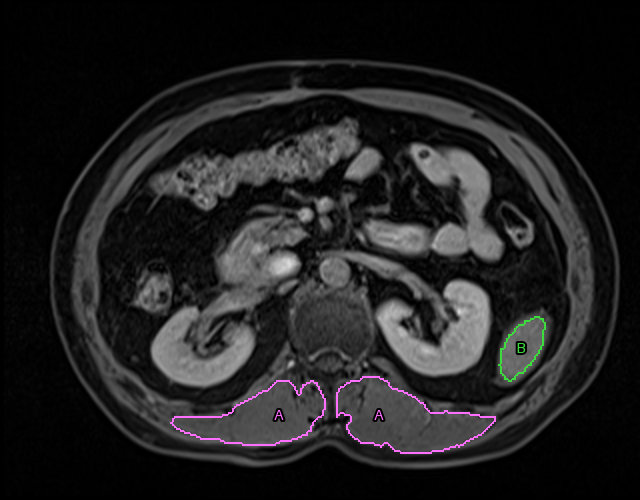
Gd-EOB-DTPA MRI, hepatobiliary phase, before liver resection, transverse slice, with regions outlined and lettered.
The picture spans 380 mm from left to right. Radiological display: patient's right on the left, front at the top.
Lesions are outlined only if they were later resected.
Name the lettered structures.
A: paraspinal muscle group
B: spleen